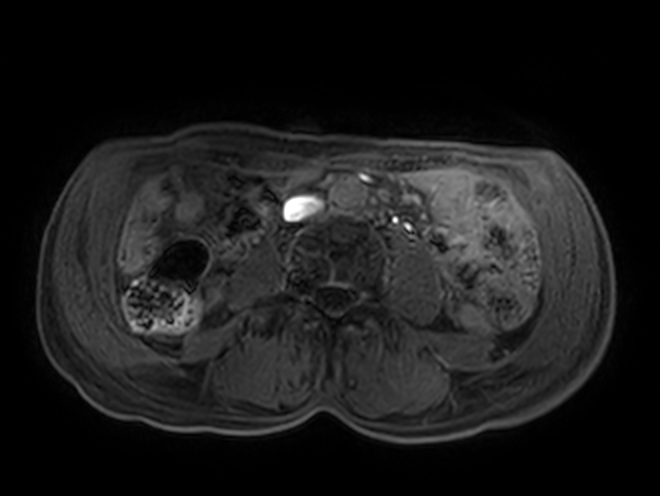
Liver MRI in the hepatobiliary phase after gadoxetic acid, axial image.
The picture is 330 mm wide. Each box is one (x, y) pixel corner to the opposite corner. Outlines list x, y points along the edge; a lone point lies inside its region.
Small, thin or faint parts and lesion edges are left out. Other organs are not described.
Right paraspinal muscle group (erector spinae): (214, 338) to (309, 409). Left paraspinal muscle group (erector spinae): (350, 340) to (447, 417).